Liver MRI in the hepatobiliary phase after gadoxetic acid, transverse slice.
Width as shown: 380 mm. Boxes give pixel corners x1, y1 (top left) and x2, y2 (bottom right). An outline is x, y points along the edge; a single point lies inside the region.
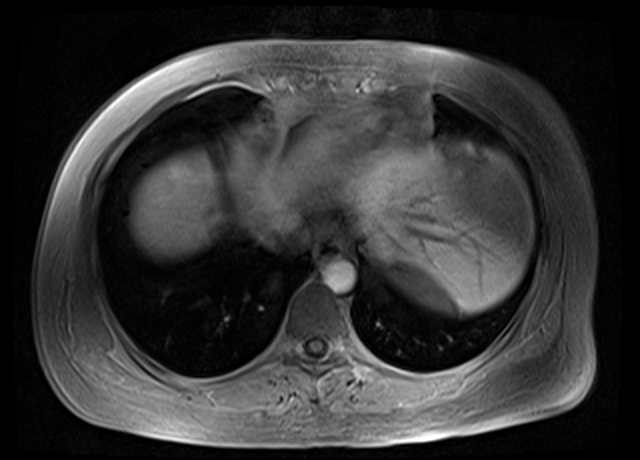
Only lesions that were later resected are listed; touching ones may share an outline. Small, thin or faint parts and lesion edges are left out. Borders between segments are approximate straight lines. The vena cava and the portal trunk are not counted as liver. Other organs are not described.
The liver is seen at x1=134 y1=148 x2=289 y2=255 and x1=346 y1=150 x2=521 y2=307. Spleen: outline 396,262 409,262 427,274 441,286 447,297 455,302 459,313 440,315 414,301 389,275 386,275 386,268.
No resected lesion lies on this slice.